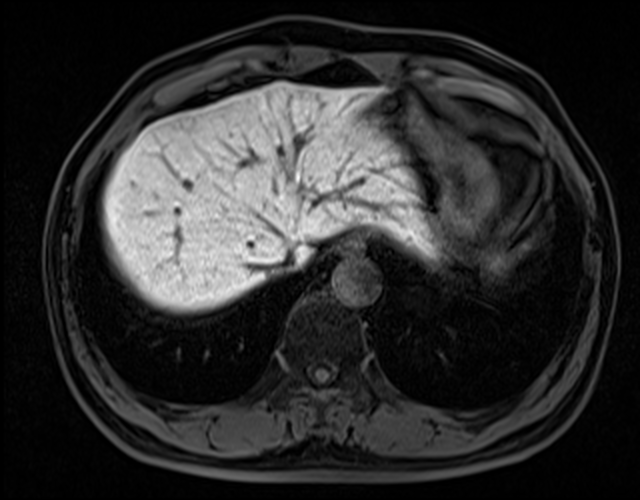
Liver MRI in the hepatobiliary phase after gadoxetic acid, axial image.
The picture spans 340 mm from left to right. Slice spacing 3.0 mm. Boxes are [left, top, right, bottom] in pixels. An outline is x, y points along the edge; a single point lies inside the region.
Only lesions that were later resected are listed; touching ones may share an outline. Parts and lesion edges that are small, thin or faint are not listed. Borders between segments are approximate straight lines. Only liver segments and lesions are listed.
Couinaud segment II lies at (358, 176). Couinaud segment IV is seen at (252, 144). Couinaud segment VII lies at (181, 289). Couinaud segment VIII: (160, 210).